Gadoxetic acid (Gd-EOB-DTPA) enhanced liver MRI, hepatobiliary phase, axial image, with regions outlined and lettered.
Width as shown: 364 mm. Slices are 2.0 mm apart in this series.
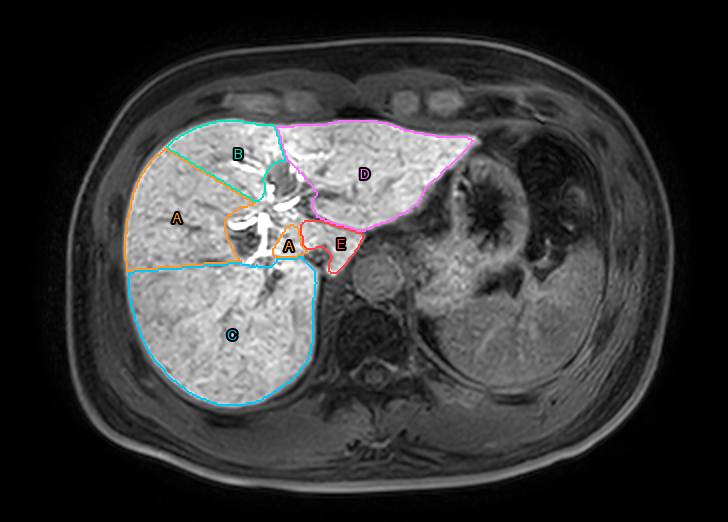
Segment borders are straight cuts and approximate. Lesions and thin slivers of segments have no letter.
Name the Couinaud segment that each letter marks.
A: segment 5
B: segment 4
C: segment 6
D: segment 2
E: segment 1